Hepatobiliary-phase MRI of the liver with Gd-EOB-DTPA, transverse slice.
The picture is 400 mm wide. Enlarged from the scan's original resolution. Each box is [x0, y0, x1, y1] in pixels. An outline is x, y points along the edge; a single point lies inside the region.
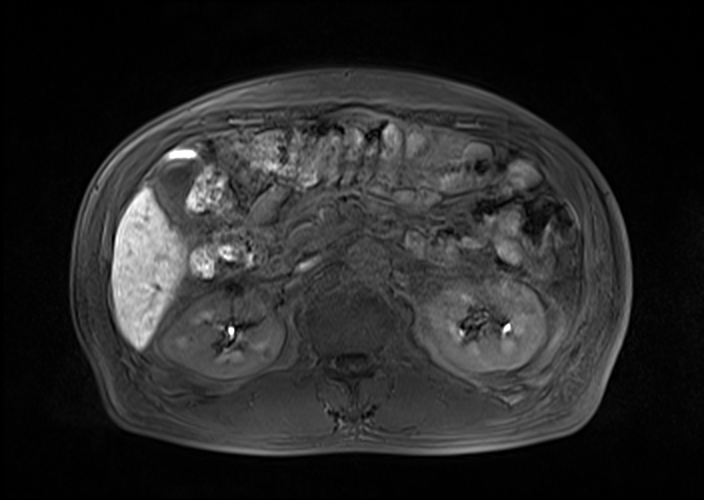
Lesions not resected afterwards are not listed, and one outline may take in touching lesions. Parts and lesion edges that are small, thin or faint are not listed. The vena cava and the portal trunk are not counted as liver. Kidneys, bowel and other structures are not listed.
Liver: [112, 190, 183, 347]. Right paraspinal musculature: [200, 386, 349, 435]. The left paraspinal musculature occupies [362, 374, 517, 431].